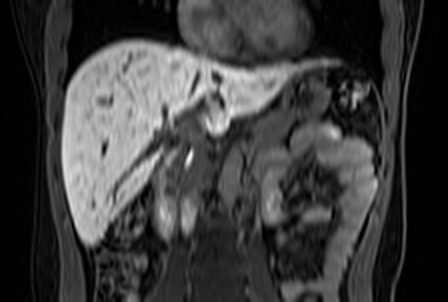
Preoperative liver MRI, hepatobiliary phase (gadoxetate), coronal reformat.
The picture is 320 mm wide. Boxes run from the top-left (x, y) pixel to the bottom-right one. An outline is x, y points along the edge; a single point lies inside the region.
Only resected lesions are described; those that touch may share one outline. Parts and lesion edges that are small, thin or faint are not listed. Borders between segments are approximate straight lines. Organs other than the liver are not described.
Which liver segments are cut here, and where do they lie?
Segment I is seen at outline 209,92 215,92 219,97 229,118 229,124 223,133 208,133 200,124 204,106 198,104 198,101 202,101. Segment II occupies outline 306,59 329,61 321,62 318,66 305,66 303,70 295,70 293,74 289,74 262,108 225,108 220,97 216,95 216,63 221,67 270,67 273,63 304,63. Segment IV lies at outline 192,55 195,59 207,59 209,63 215,63 217,72 215,91 209,91 202,100 197,101 197,104 192,104 194,89 198,86 194,79. Segment V lies at outline 64,117 161,118 161,124 153,131 153,145 159,153 145,183 129,200 120,205 118,173 114,164 100,150 87,150 64,137. Segment VI: outline 63,134 69,143 75,143 77,147 84,147 87,151 100,151 113,164 117,173 119,208 115,210 101,237 95,242 84,242 72,216 62,166. Segment VIII is seen at outline 122,38 149,38 151,42 164,42 191,55 193,82 197,86 189,107 175,116 162,117 64,116 68,85 78,68 97,50 103,50 111,42 120,42.